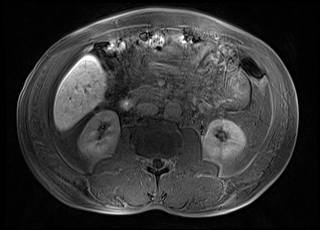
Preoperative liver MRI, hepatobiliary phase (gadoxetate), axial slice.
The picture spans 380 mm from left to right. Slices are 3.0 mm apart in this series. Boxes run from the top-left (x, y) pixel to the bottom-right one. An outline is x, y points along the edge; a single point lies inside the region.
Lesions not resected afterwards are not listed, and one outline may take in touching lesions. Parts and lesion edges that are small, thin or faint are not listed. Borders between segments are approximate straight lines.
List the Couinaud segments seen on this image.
Segments V and VI.
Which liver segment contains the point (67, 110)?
Segment VI (right posterior section, inferior).
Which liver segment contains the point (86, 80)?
Segment V (right anterior section, inferior).
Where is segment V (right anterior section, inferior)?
Outline 87,56 92,57 97,61 104,74 104,90 100,99 74,97 57,93 60,84 70,70 82,58.